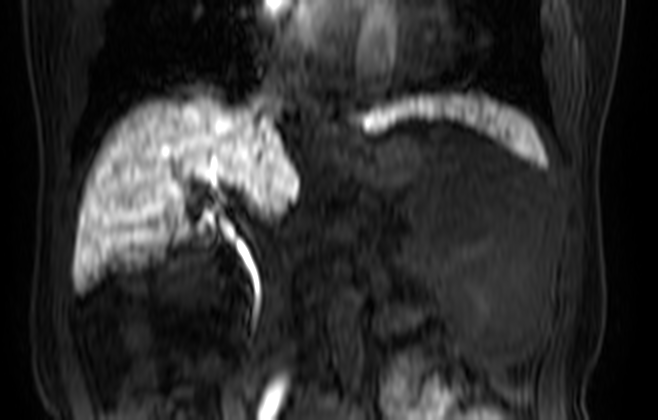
Hepatobiliary-phase MRI of the liver with Gd-EOB-DTPA, coronal reformat.
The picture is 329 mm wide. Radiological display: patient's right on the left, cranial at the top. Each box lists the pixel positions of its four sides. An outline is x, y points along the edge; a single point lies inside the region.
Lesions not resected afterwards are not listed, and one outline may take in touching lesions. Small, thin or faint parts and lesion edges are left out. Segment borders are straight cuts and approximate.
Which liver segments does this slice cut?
Couinaud segments I, II, IV, V and VIII.
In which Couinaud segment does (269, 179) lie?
Couinaud segment I.
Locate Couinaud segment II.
Outline (449, 92) (490, 96) (532, 120) (545, 166) (531, 167) (516, 151) (485, 135) (482, 123) (469, 123) (462, 115) (401, 115) (380, 135) (369, 135) (362, 130) (362, 121) (350, 114) (370, 112) (372, 105) (365, 100).
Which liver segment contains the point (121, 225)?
Couinaud segment V.